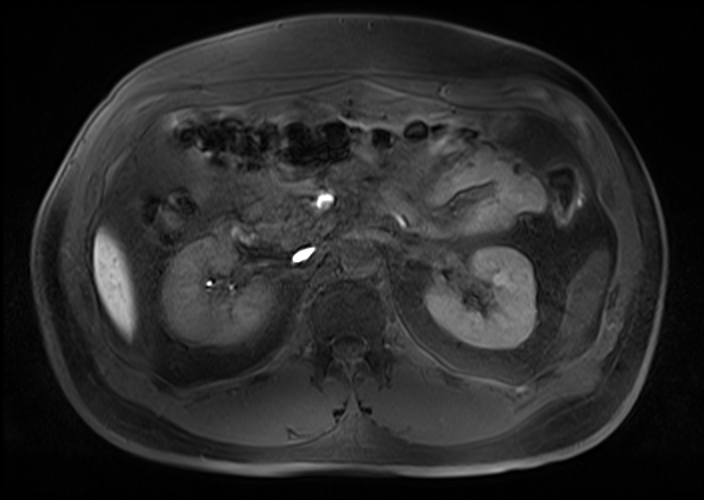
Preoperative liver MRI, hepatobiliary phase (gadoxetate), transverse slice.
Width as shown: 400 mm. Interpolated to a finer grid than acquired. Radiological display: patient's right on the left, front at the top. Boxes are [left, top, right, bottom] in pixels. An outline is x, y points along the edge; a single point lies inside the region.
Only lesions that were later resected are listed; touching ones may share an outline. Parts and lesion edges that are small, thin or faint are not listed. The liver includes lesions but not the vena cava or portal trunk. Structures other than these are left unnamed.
The liver occupies [94, 228, 133, 337]. The spleen is seen at outline 596,262 601,262 605,266 605,275 597,288 595,301 587,318 587,325 578,327 573,337 564,343 570,325 572,296 584,281 588,270. The right paraspinal muscle group (erector spinae) lies at [184, 366, 347, 443]. The left paraspinal muscle group (erector spinae) is seen at [358, 364, 513, 443].